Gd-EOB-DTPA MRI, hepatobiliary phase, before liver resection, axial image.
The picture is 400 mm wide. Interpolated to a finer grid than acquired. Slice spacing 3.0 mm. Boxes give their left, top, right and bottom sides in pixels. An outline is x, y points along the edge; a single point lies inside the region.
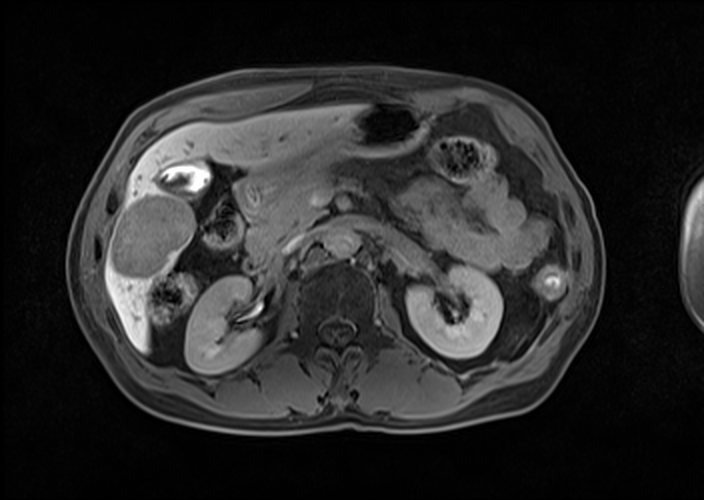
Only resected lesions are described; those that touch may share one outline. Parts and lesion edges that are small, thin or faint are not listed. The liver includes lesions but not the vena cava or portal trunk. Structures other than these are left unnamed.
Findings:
- Liver: outline (340, 104) (369, 104) (369, 109) (307, 153) (279, 165) (254, 169) (196, 157) (160, 167) (153, 174) (156, 188) (183, 200) (195, 212) (195, 231) (173, 267) (149, 288) (149, 353) (140, 353) (112, 307) (104, 272) (110, 240) (126, 205) (128, 176) (142, 154) (186, 124) (231, 124) (272, 112)
- Right paraspinal musculature: left=212, top=356, right=329, bottom=417
- Left paraspinal musculature: left=344, top=352, right=459, bottom=417
- Focal liver lesion: left=110, top=194, right=195, bottom=277; measuring 56 mm on this slice; darker than the surrounding parenchyma